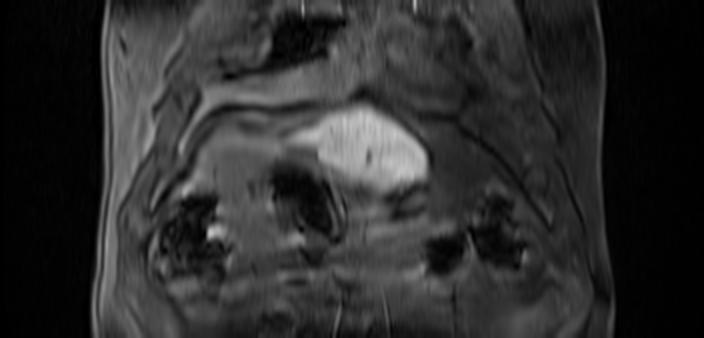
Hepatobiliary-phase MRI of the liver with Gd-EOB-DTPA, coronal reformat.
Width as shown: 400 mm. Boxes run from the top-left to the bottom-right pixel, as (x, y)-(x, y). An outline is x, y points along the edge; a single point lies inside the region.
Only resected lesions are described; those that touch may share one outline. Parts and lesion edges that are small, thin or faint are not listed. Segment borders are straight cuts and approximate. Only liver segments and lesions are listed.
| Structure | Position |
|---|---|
| segment II (left lateral section, superior) | outline (353, 106) (374, 106) (383, 116) (390, 116) (403, 131) (314, 131) (327, 116) (334, 116) (337, 111) (350, 111) |
| segment III (left lateral section, inferior) | outline (312, 132) (406, 132) (409, 137) (416, 137) (423, 148) (429, 149) (425, 154) (425, 178) (414, 179) (412, 184) (351, 184) (349, 179) (341, 179) (332, 168) (323, 168) (318, 159) (312, 157) (318, 151) (310, 141) |
| segment IV (left medial section) | outline (307, 132) (311, 132) (309, 141) (317, 149) (316, 152) (309, 152) (307, 157) (274, 157) (272, 152) (262, 151) (263, 148) (288, 148) (297, 137) (304, 137) |